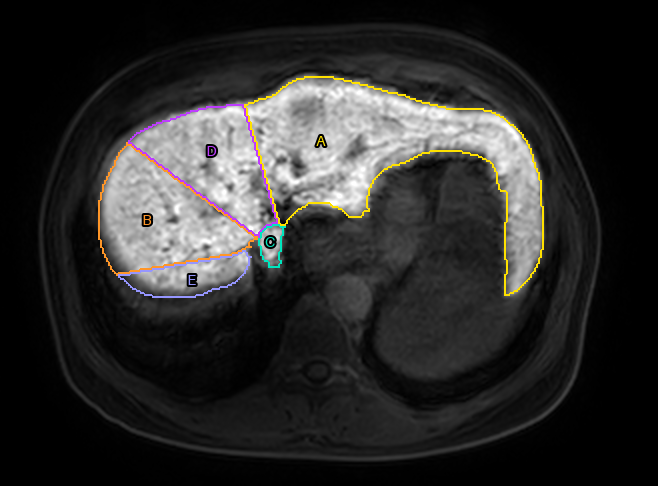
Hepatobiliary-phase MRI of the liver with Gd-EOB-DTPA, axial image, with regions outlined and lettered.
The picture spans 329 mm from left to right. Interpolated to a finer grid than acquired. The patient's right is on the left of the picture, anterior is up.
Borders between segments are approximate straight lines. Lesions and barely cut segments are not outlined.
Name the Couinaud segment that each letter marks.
A: segment II
B: segment VIII
C: segment I
D: segment IV
E: segment VII